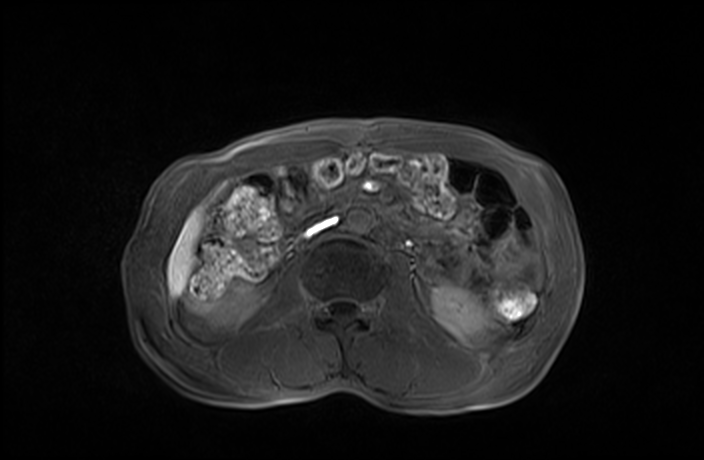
Gd-EOB-DTPA MRI, hepatobiliary phase, before liver resection, transverse slice.
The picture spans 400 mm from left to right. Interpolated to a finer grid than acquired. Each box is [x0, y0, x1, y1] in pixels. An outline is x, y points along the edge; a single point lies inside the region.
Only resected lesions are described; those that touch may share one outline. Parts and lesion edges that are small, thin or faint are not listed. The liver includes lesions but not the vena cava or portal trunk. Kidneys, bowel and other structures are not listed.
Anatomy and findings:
- Liver: outline 194,210 201,212 199,235 195,238 195,261 189,270 189,277 181,295 170,297 166,287 168,258 180,230
- Right paraspinal muscle group (erector spinae): outline 274,332 327,334 335,344 335,365 319,383 311,385 284,385 274,379 271,387 246,387 236,385 222,375 218,358 224,350
- Left paraspinal muscle group (erector spinae): outline 360,334 377,336 382,344 387,344 394,336 421,338 465,354 475,362 475,379 445,393 412,393 403,389 390,393 370,387 352,365 352,348